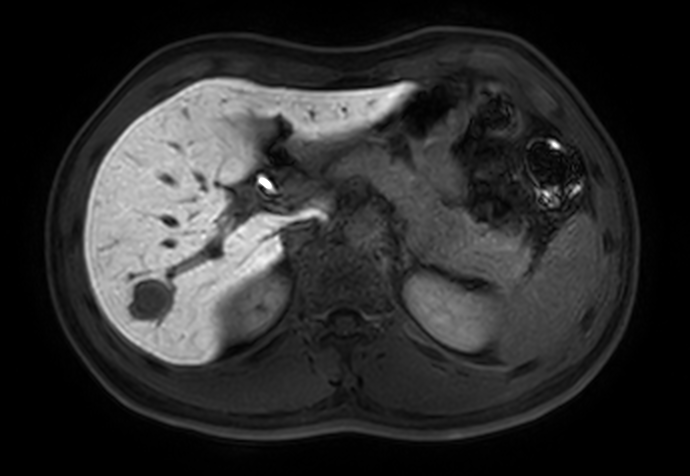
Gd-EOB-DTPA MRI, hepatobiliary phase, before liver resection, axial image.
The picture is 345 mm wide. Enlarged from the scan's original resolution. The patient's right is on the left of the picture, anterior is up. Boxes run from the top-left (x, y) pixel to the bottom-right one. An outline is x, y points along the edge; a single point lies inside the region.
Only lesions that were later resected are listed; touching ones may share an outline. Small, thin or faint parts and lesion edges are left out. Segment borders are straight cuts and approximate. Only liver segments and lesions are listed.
Located structures:
- Segment 3: outline 394,84 409,84 411,89 381,117 337,135 302,137 278,111 280,88 365,90
- Segment 4: outline 216,78 277,88 279,113 257,126 255,159 243,173 170,99 192,84
- Segment 5: outline 168,100 241,174 217,184 225,192 225,207 215,233 86,231 90,192 106,154 132,122 and outline 260,214 267,214 268,216 277,216 278,218 281,218 279,225 275,228 275,233 232,233 232,232 235,232 240,226 243,226 250,218 253,218 254,216 259,216
- Segment 6: outline 86,232 215,234 203,248 208,258 220,255 222,240 228,234 275,234 279,253 263,269 228,289 219,300 215,353 201,363 172,363 126,337 102,309 86,265
- Hepatic lesion: outline 138,280 161,280 169,288 171,307 161,317 136,319 130,313 132,286; lying in segment 6; 23 mm across on this slice; darker than the surrounding parenchyma